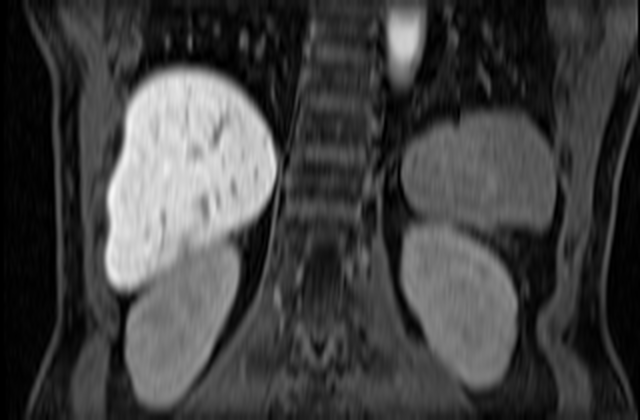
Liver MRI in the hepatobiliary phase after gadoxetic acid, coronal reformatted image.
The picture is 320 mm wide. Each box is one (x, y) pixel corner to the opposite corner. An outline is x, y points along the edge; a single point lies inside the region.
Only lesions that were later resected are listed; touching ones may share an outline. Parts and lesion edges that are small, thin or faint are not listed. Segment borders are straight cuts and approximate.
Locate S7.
(120, 70) to (271, 146).
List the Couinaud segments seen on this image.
S6 and S7.
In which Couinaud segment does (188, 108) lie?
S7.
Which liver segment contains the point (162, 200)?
S6.